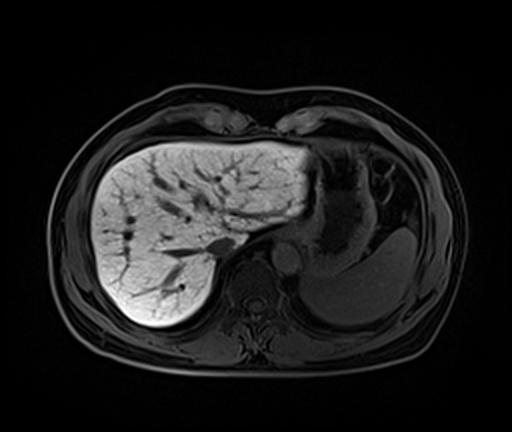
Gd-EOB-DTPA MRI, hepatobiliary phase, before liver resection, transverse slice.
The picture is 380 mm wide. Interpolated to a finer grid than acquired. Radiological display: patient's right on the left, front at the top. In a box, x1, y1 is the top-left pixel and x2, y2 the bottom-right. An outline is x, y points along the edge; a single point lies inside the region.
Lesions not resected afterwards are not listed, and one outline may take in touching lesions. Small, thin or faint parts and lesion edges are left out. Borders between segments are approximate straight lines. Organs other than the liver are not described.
Segment 1 is seen at outline 220,228 233,228 234,230 243,230 244,232 247,232 247,239 241,245 234,245 234,242 231,239 228,239 227,237 220,237 218,239 216,237 216,230 219,230. Segment 2 occupies outline 176,142 230,146 275,142 301,148 305,152 301,170 305,188 301,198 301,209 285,219 266,223 249,231 233,227 220,227 215,231 210,229. Segment 4: outline 170,142 177,144 209,227 108,173 112,166 126,156 150,146. Segment 7 occupies outline 204,250 211,254 215,262 209,291 199,307 189,315 167,325 148,325 126,315 104,289 98,277 98,268 102,266. Segment 8 lies at outline 106,174 213,230 217,239 203,251 98,267 92,245 92,206 98,186.